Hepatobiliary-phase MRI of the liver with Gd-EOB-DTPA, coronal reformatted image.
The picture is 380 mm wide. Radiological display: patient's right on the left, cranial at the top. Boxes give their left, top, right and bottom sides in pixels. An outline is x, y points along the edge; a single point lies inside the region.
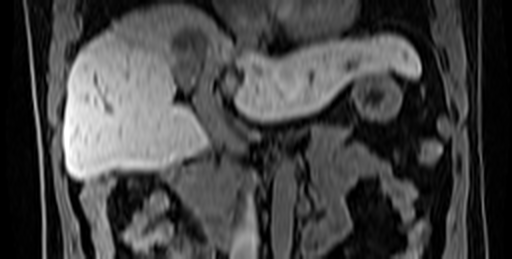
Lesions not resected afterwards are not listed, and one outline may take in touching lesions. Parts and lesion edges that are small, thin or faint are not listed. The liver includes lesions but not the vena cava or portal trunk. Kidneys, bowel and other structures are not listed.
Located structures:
- Liver: box left=62, top=4, right=423, bottom=177
- Spleen: outline (439, 117) (446, 117) (447, 118) (447, 124) (451, 130) (451, 132) (449, 134) (449, 136) (448, 137) (443, 137) (442, 136) (442, 134) (438, 132) (438, 118)
- Focal liver lesion: outline (181, 28) (204, 28) (209, 37) (207, 55) (195, 65) (195, 79) (192, 84) (179, 84) (170, 71) (170, 65) (178, 63) (178, 57) (173, 56) (170, 51) (170, 37); 46 mm across on this slice; hypointense relative to the liver